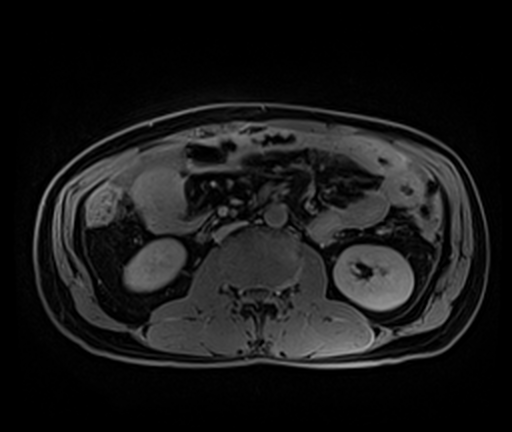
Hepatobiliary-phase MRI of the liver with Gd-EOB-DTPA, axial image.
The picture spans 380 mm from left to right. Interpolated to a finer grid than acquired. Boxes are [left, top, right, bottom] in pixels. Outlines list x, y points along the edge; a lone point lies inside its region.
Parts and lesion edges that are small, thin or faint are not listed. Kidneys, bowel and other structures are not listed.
The right paraspinal musculature occupies outline 218,316 234,324 236,318 253,320 255,341 250,330 244,329 247,347 231,355 216,353 203,343 199,345 211,355 176,353 148,345 148,330 164,318 211,322. Left paraspinal musculature: outline 290,310 326,324 334,318 363,322 373,332 373,343 337,355 290,357 280,351 276,357 264,324 285,322.